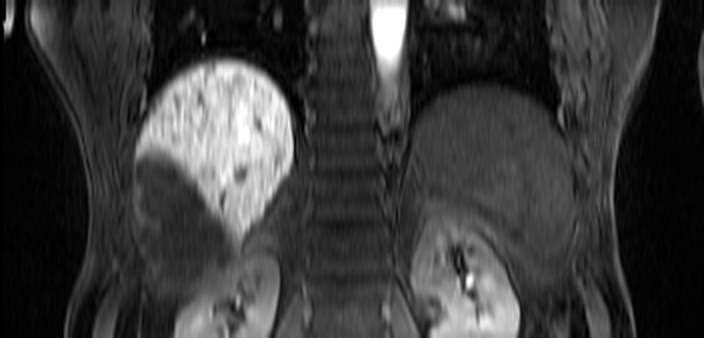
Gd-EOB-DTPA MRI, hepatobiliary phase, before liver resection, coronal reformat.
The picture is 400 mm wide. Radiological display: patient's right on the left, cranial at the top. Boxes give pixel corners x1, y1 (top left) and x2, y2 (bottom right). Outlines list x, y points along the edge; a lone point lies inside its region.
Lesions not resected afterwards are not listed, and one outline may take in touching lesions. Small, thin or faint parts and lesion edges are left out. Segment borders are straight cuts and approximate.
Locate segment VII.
Outline 219,58 234,58 237,63 248,63 251,69 260,69 269,75 289,107 293,147 139,147 140,133 156,107 162,104 162,96 168,93 174,80 182,79 193,63 216,63.
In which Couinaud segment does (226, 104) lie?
Segment VII.
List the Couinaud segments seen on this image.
Segments VI and VII.
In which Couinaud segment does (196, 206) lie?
Segment VI.
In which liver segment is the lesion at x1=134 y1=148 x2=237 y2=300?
Segment VI.
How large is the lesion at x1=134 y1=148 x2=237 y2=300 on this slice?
About 87 mm.
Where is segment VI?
Outline 137,147 293,148 293,162 277,199 247,233 241,244 243,252 225,273 214,279 191,279 162,300 155,300 152,291 158,286 148,278 148,249 134,194.